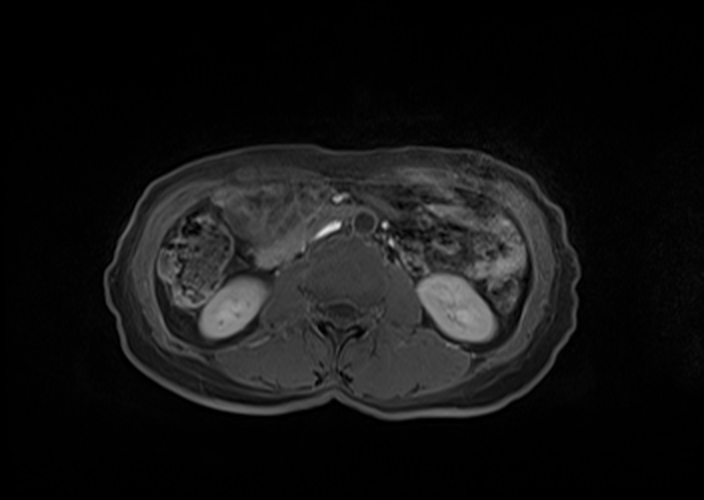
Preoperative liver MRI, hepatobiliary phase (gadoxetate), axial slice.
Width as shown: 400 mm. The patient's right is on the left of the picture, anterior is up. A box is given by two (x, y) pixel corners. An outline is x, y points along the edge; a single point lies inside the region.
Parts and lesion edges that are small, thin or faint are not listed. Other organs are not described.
The right paraspinal musculature occupies outline (296, 332) (304, 338) (311, 334) (327, 346) (329, 361) (323, 371) (315, 374) (313, 381) (280, 385) (248, 379) (230, 371) (220, 361) (220, 352) (224, 350) (270, 338) (285, 338). Left paraspinal musculature: outline (380, 340) (418, 348) (457, 350) (469, 356) (469, 367) (457, 379) (441, 387) (416, 387) (397, 395) (362, 391) (354, 385) (354, 378) (346, 369) (344, 352) (352, 342) (367, 342) (377, 350).